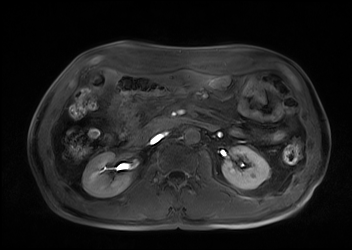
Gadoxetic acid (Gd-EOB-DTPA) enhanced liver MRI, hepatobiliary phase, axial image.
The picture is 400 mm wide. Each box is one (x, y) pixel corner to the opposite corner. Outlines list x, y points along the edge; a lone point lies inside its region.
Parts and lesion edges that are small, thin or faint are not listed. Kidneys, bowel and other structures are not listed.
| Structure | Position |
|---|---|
| right paraspinal muscle group (erector spinae) | outline 147,187 154,189 157,193 167,192 172,196 172,202 167,212 162,217 141,219 120,218 102,215 91,209 94,206 101,205 124,205 129,201 131,196 |
| left paraspinal muscle group (erector spinae) | outline 202,187 209,187 225,193 230,197 255,202 257,204 257,209 249,213 221,218 208,216 191,217 186,214 185,209 180,202 180,195 186,191 193,191 196,193 |